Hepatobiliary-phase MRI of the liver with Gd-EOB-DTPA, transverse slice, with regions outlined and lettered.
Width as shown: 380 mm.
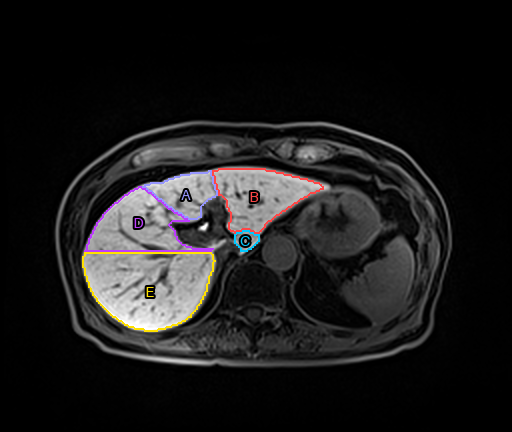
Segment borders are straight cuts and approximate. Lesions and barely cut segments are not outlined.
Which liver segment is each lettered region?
A: segment 4
B: segment 3
C: segment 1
D: segment 5
E: segment 6